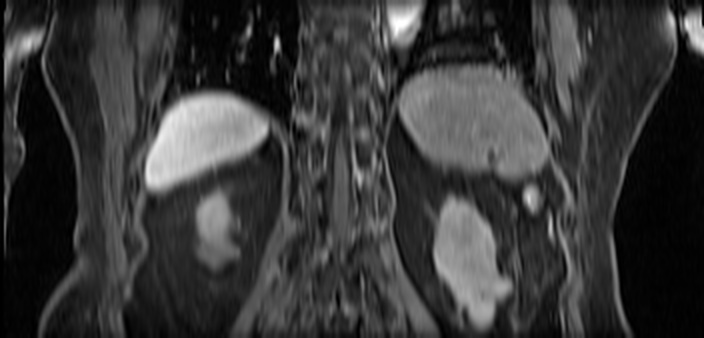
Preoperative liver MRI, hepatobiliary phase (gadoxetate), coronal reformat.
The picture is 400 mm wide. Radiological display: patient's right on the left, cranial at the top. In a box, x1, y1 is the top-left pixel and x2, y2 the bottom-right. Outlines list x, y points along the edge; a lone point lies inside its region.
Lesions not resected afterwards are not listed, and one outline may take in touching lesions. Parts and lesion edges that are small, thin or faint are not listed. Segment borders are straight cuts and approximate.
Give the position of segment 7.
x1=150 y1=95 x2=267 y2=153.
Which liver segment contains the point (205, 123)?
Segment 7.
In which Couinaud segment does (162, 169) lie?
Segment 6.
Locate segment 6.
x1=144 y1=153 x2=241 y2=189.
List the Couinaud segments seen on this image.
Segments 6 and 7.